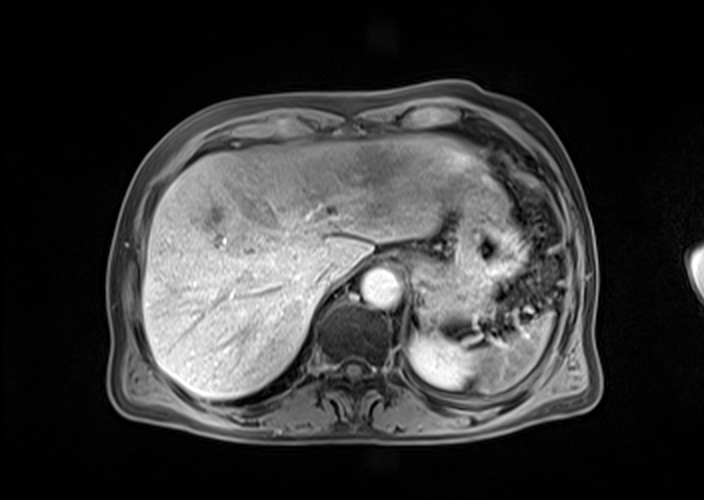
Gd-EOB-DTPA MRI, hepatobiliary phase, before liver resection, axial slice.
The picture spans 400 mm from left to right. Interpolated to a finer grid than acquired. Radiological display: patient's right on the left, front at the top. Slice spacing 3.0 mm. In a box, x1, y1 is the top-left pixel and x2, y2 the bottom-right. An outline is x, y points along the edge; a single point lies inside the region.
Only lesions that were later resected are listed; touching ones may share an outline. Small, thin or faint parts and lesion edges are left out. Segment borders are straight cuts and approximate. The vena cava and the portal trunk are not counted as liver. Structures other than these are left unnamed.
The liver is seen at outline 412,136 445,138 471,158 471,165 448,175 441,184 437,192 439,215 429,233 374,243 371,253 339,277 327,269 321,272 317,278 321,295 305,335 295,355 275,377 243,395 206,397 160,367 144,321 148,246 158,204 188,168 214,154. The spleen occupies outline 548,314 551,314 549,335 539,359 529,371 499,391 482,389 478,383 478,374 498,350 505,350 520,338 527,338 536,322. The focal liver lesion occupies outline 216,206 223,206 223,215 219,223 208,223 210,210, lying in S8, measuring 13 mm on this slice, hypointense relative to the liver.